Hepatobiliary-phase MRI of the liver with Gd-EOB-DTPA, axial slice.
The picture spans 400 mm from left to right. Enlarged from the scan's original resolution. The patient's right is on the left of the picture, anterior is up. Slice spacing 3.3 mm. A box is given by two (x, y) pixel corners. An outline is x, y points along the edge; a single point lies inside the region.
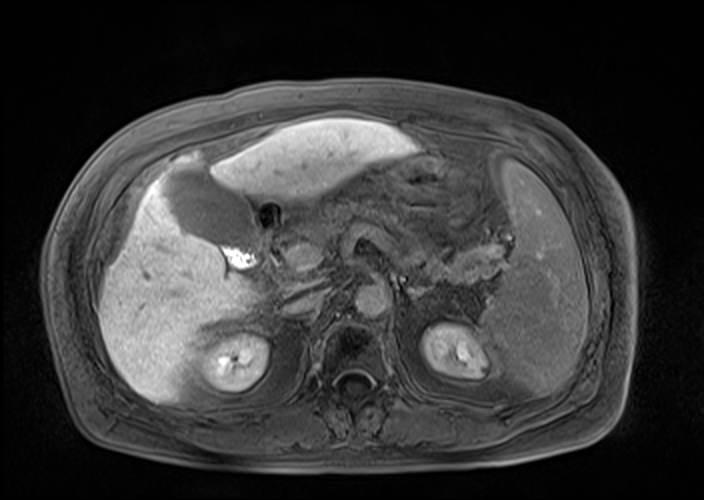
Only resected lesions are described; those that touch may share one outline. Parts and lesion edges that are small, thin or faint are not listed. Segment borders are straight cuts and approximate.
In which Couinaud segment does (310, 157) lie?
Segment III (left lateral section, inferior).
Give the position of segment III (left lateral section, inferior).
Outline (324, 118) (381, 122) (405, 134) (417, 146) (417, 151) (376, 159) (329, 187) (311, 193) (228, 189) (210, 173) (212, 164) (284, 128).
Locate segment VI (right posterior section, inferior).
Outline (112, 262) (120, 268) (175, 282) (182, 288) (249, 308) (241, 317) (216, 321) (199, 330) (175, 403) (160, 403) (140, 395) (122, 379) (108, 355) (100, 325) (100, 296) (104, 276).
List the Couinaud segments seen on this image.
Segments III, IV, V and VI.
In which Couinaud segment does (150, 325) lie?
Segment VI (right posterior section, inferior).